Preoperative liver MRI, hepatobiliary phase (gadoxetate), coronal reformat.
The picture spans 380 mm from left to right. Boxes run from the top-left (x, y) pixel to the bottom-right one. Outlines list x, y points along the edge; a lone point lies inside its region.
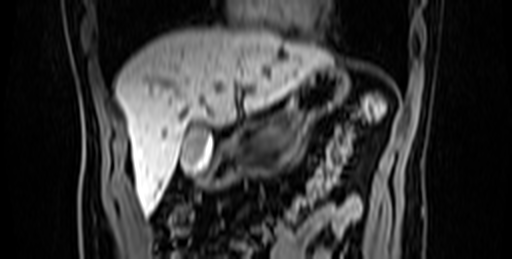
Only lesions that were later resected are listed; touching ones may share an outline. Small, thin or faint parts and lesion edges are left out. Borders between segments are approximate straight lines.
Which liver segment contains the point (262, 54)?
Segment II.
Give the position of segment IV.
Outline 195,28 226,28 237,37 241,84 237,84 233,90 235,116 227,124 190,120 190,101 194,95 196,79 192,67 192,33.
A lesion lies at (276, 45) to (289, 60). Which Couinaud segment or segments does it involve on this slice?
Segment II.
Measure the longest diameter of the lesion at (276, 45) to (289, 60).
About 13 mm.
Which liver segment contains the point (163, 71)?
Segment VIII.
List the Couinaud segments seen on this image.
Segments II, III, IV, V and VIII.